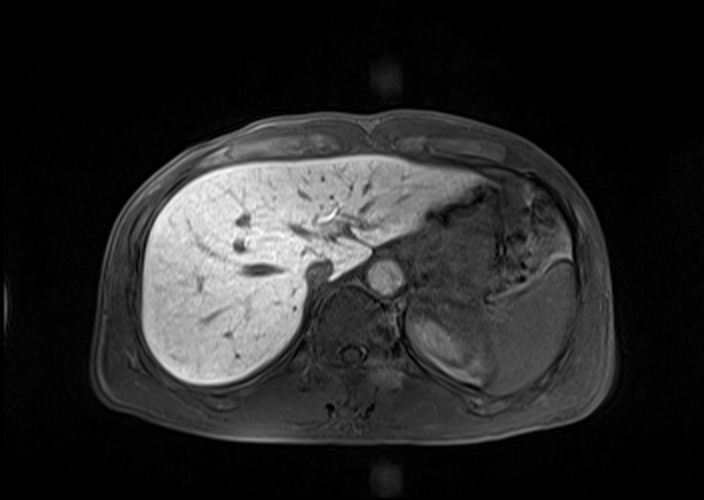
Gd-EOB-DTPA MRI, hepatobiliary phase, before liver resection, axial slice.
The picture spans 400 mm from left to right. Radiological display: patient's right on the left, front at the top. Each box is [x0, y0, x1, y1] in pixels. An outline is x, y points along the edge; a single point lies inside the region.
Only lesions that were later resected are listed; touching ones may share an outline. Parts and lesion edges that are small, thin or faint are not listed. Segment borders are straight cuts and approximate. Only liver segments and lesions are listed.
Segment I lies at (346, 253). Segment II lies at (384, 197). Segment IV lies at (307, 194). Segment VII lies at (206, 327). Segment VIII: (212, 222).
This slice passes through no resected lesion.